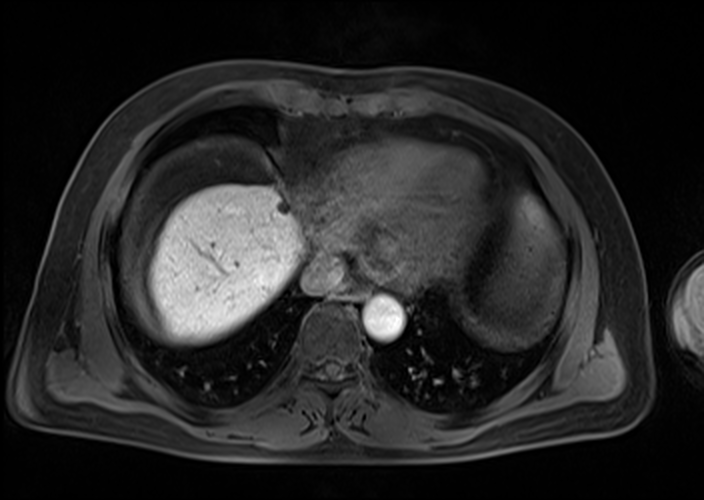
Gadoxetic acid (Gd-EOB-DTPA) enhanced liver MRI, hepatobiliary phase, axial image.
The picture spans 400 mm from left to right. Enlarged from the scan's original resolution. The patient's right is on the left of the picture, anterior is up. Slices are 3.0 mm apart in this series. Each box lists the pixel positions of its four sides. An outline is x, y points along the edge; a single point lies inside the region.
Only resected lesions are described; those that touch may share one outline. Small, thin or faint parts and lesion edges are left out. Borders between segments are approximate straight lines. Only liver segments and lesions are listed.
{"segment IV": "outline (256, 186) (271, 190) (277, 198) (277, 211) (289, 218) (295, 232) (295, 243) (291, 253) (276, 228) (272, 225) (268, 217) (266, 204) (258, 193)", "segment VII": "left=156, top=302, right=265, bottom=341", "segment VIII": "left=152, top=186, right=295, bottom=301"}